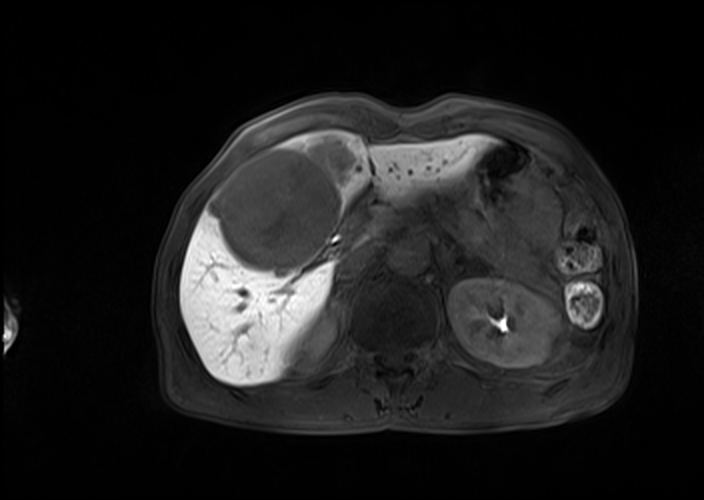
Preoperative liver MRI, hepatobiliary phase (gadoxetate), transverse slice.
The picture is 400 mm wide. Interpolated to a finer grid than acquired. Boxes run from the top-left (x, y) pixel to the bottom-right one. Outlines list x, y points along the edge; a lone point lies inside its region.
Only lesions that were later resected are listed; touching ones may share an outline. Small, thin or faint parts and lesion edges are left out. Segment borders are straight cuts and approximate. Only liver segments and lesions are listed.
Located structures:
- S3: (368, 134) to (489, 199)
- S4: outline 322,130 359,136 367,152 371,174 345,206 337,227 256,157 296,136
- S5: outline 254,158 337,228 323,252 323,263 331,266 331,275 184,321 180,307 180,278 192,236 202,223 202,216 214,194
- S6: outline 326,276 331,276 327,295 291,342 285,365 275,379 238,385 210,373 190,337 186,320
- Focal liver lesion: (208, 134) to (363, 269); located in S5, partly also S4; measuring 92 mm on this slice; hypointense relative to the liver